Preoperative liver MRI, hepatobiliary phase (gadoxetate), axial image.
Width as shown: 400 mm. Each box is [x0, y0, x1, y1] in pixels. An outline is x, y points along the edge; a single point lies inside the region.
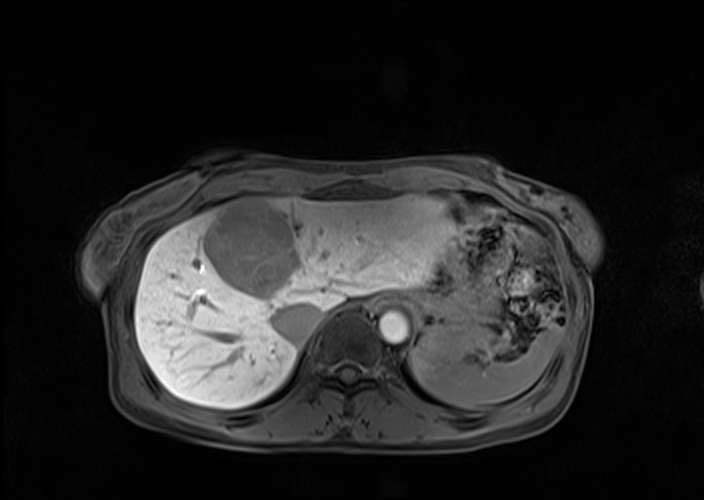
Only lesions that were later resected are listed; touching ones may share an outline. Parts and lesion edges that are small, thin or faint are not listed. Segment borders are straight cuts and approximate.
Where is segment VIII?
Outline 144,264 193,276 200,282 222,288 305,303 278,311 273,316 273,329 269,331 154,371 138,347 134,321.
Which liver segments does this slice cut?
Segments I, II, IV, VII and VIII.
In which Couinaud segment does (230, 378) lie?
Segment VII.
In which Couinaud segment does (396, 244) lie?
Segment II.
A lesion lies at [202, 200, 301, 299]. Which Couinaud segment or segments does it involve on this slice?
Segment IV.
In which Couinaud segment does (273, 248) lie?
Segment IV.
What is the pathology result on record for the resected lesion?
Hepatocellular carcinoma.